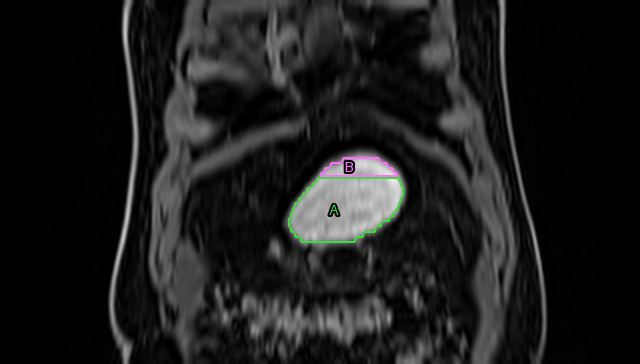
Preoperative liver MRI, hepatobiliary phase (gadoxetate), coronal reformat, with lettered outlines.
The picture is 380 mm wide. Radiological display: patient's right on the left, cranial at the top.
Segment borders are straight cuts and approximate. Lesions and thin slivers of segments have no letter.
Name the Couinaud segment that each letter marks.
A: S3
B: S2